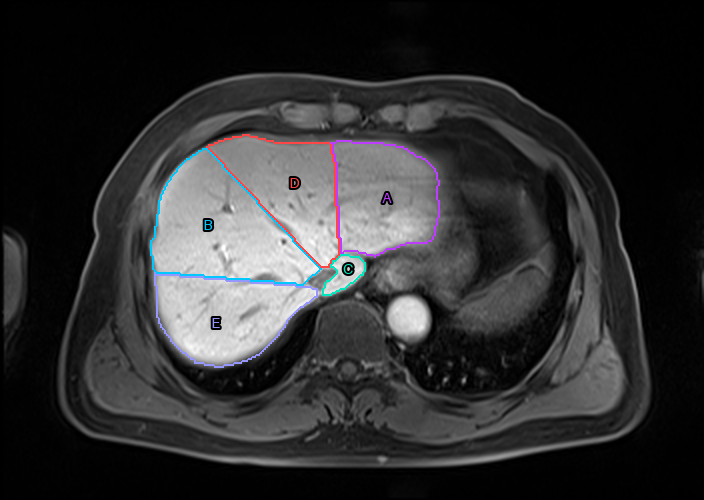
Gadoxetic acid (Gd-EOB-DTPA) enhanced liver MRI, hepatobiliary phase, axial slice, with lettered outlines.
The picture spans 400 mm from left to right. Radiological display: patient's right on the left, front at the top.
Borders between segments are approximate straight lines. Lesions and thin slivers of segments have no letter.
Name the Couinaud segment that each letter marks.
A: S2
B: S8
C: S1
D: S4
E: S7